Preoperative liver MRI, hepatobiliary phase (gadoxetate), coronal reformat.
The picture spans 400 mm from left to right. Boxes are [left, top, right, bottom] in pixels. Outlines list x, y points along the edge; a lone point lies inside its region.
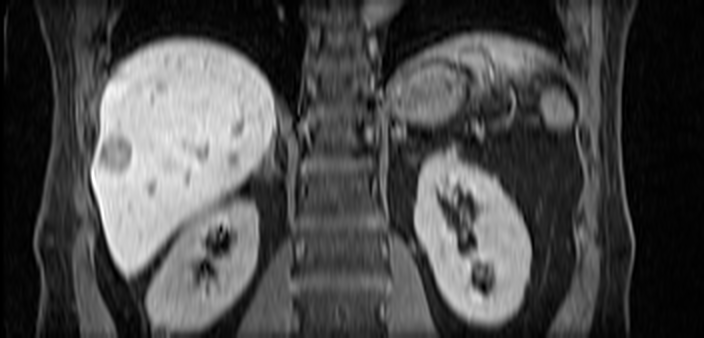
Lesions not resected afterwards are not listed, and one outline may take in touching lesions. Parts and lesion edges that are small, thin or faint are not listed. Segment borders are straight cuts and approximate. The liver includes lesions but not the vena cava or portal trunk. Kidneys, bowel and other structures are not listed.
The liver lies at [92, 37, 275, 274]. The spleen occupies [544, 95, 571, 126]. The lesion lies at [98, 132, 133, 173], lying in segment VI, 25 mm across on this slice, hypointense relative to the liver.